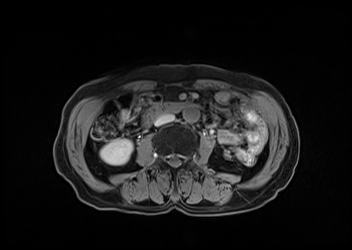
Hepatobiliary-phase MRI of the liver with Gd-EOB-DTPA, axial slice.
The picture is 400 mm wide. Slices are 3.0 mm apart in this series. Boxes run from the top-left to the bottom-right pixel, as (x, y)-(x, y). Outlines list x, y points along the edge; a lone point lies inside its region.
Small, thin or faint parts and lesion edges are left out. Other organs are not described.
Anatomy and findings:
- Right paraspinal musculature: outline (142, 173) (144, 173) (147, 177) (148, 183) (156, 181) (160, 173) (167, 175) (168, 188) (166, 193) (162, 194) (163, 203) (158, 203) (149, 196) (141, 200) (130, 200) (122, 193) (123, 184) (125, 182) (136, 182) (138, 176)
- Left paraspinal musculature: outline (181, 174) (188, 175) (193, 180) (201, 184) (204, 183) (206, 177) (212, 178) (216, 184) (229, 184) (231, 186) (229, 199) (223, 203) (216, 203) (203, 196) (198, 203) (188, 203) (188, 197) (184, 195) (180, 185)